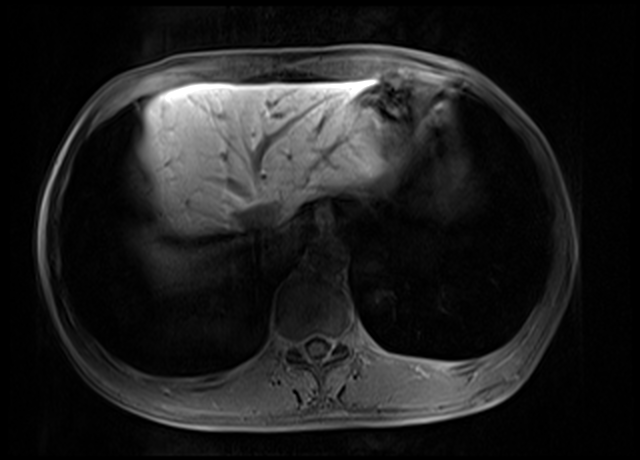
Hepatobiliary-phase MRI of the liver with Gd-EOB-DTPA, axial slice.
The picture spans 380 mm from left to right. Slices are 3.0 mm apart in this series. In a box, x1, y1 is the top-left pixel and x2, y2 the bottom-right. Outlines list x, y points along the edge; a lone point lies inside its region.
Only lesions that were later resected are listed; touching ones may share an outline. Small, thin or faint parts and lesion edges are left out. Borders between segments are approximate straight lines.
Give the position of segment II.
Outline 370,80 373,80 373,85 362,85 353,101 360,108 369,110 377,120 379,147 387,162 385,171 367,183 332,187 301,203 264,201 248,84.
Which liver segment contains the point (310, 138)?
Segment II.
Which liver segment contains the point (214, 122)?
Segment IV.
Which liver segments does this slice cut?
Segments II, IV, VII and VIII.
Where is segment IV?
Outline 192,84 247,84 263,201 254,203 241,189 200,161 154,105 158,96.
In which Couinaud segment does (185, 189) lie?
Segment VIII.